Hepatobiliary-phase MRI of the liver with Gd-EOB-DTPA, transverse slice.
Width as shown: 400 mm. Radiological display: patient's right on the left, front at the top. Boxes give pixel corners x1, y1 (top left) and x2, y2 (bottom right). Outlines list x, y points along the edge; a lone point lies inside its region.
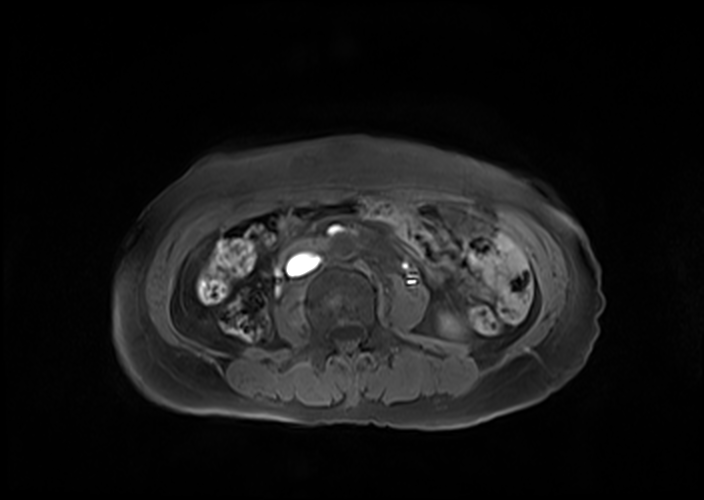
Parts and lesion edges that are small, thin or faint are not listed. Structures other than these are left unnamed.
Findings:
- Right paraspinal muscle group: x1=226 y1=362 x2=345 y2=405
- Left paraspinal muscle group: x1=358 y1=350 x2=473 y2=403